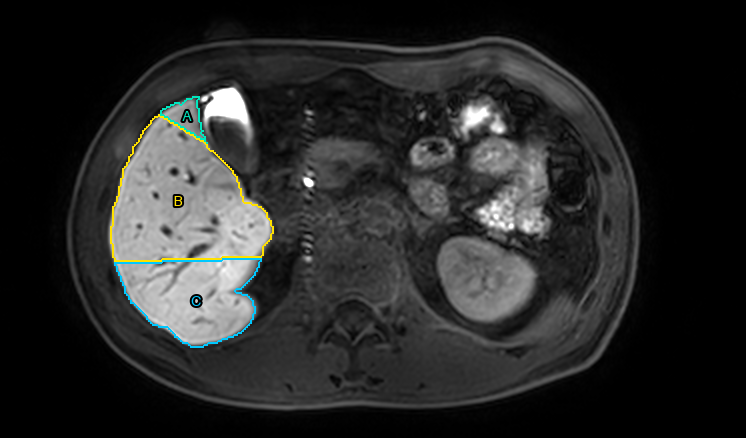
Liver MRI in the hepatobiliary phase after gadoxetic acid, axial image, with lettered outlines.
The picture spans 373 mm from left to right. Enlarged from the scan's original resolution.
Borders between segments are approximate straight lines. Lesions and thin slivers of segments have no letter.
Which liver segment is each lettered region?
A: S4
B: S5
C: S6